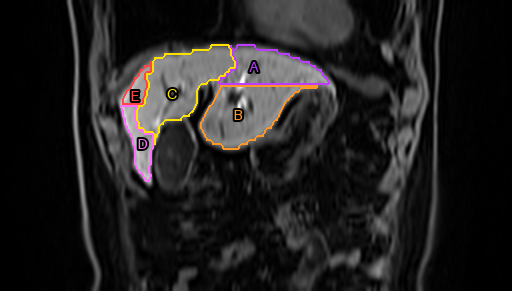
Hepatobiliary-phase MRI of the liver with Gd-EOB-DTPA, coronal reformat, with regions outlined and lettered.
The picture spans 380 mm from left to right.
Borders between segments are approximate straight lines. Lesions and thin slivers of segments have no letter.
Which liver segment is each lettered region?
A: segment II (left lateral section, superior)
B: segment III (left lateral section, inferior)
C: segment IV (left medial section)
D: segment V (right anterior section, inferior)
E: segment VIII (right anterior section, superior)